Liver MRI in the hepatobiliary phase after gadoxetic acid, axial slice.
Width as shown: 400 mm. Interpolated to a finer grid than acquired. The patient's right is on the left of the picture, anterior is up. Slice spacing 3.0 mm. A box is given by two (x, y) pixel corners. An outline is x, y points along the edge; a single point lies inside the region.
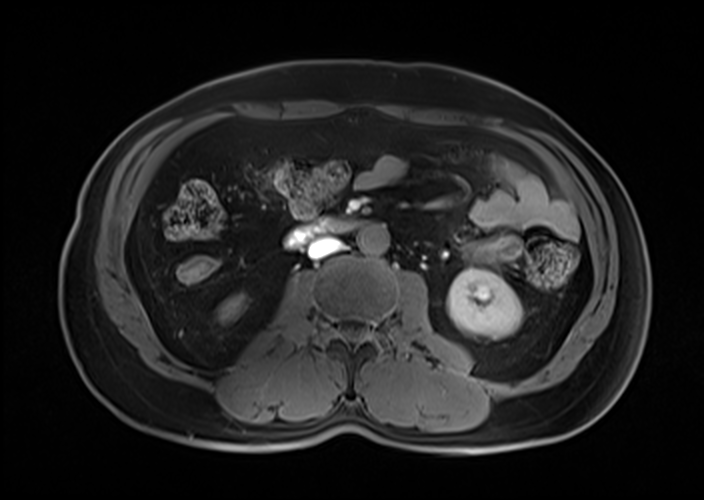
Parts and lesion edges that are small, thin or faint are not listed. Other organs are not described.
On this slice:
- Right paraspinal musculature: (218, 340)-(341, 421)
- Left paraspinal musculature: (358, 352)-(483, 431)